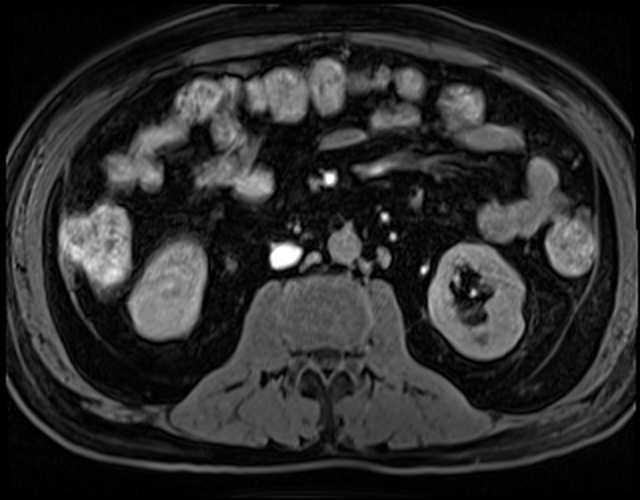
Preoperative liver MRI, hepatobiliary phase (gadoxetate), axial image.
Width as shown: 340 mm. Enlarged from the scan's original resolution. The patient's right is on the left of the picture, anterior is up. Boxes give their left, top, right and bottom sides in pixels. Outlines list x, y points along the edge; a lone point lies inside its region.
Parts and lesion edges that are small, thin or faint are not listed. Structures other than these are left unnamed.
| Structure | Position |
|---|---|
| right paraspinal musculature | outline (272, 380) (284, 394) (291, 390) (317, 404) (315, 435) (302, 435) (295, 445) (273, 437) (263, 443) (228, 441) (196, 433) (172, 417) (172, 410) (186, 400) (233, 394) (248, 386) (263, 390) |
| left paraspinal musculature | outline (378, 380) (410, 392) (451, 398) (479, 410) (485, 421) (477, 431) (451, 439) (420, 439) (417, 443) (376, 439) (360, 445) (342, 431) (344, 422) (338, 413) (338, 402) (364, 386) (371, 388) |